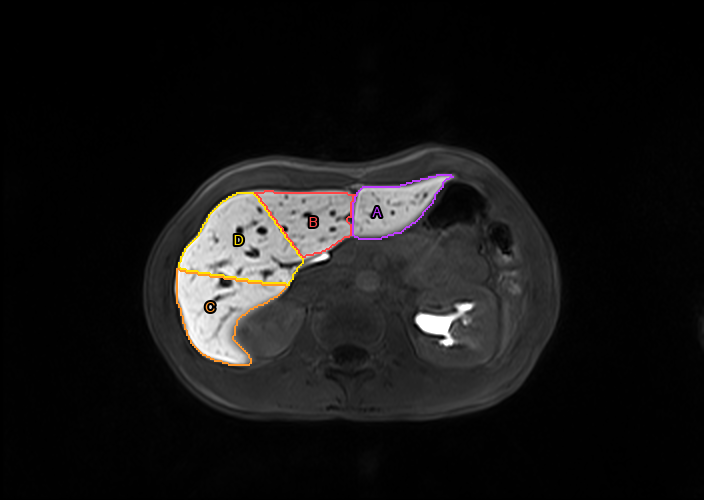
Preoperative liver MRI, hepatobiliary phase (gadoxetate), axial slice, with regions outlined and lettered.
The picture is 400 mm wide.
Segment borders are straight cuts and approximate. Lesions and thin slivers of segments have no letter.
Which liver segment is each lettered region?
A: segment 3
B: segment 4
C: segment 6
D: segment 5